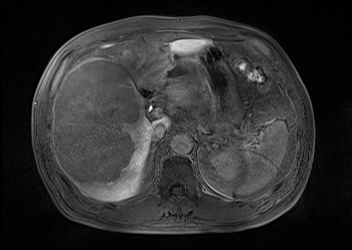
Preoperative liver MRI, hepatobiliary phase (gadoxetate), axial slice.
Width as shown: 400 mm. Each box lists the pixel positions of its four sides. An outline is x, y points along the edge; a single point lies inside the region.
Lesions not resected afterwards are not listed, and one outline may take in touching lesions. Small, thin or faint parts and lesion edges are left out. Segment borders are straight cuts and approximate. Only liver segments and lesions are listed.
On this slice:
- Segment I (caudate lobe): outline (162, 117) (167, 117) (168, 118) (168, 120) (169, 121) (169, 125) (164, 125) (163, 123) (159, 123) (156, 125) (152, 125) (152, 122) (153, 121) (154, 121) (155, 120) (159, 120)
- Segment III (left lateral section, inferior): outline (198, 38) (208, 39) (211, 41) (211, 43) (209, 46) (203, 47) (193, 52) (174, 52) (169, 46) (170, 42) (179, 39)
- Segment V (right anterior section, inferior): outline (95, 57) (111, 58) (117, 61) (125, 69) (132, 84) (136, 88) (138, 93) (142, 96) (143, 115) (150, 124) (151, 135) (150, 140) (75, 184) (59, 165) (54, 153) (52, 113) (55, 97) (67, 73) (78, 63)
- Segment VI (right posterior section, inferior): outline (149, 141) (150, 141) (148, 151) (138, 178) (138, 189) (133, 195) (117, 201) (101, 201) (89, 197) (76, 185)
- Lesion: outline (91, 60) (109, 60) (115, 63) (123, 70) (135, 90) (142, 96) (143, 116) (138, 127) (138, 143) (129, 164) (119, 178) (109, 182) (74, 179) (59, 162) (53, 145) (52, 113) (56, 100) (60, 98) (67, 73); in segment V; longest diameter 143 mm here; hypointense to the surrounding liver